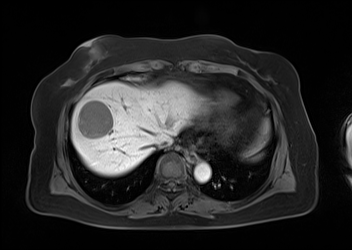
Liver MRI in the hepatobiliary phase after gadoxetic acid, axial slice.
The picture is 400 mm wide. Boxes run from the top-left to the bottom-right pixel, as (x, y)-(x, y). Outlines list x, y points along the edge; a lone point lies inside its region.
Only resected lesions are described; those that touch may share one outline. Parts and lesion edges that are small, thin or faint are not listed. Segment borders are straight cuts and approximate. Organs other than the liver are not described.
Segment 1 is seen at outline (161, 134) (166, 134) (167, 135) (171, 136) (171, 137) (172, 138) (171, 142) (169, 143) (168, 142) (166, 142) (165, 141) (162, 141) (161, 142) (157, 141) (157, 138) (158, 137) (158, 136) (159, 136). Segment 2 is seen at (153, 82)-(206, 135). Segment 4 lies at outline (111, 82) (118, 82) (135, 88) (152, 89) (155, 111) (162, 133) (155, 137) (84, 97) (93, 88). Segment 7 occupies outline (149, 148) (151, 148) (151, 150) (144, 158) (130, 169) (119, 174) (107, 175) (99, 173) (90, 167). Segment 8 lies at outline (83, 97) (153, 136) (156, 138) (156, 141) (151, 144) (148, 148) (89, 167) (76, 149) (72, 140) (73, 115) (78, 103). The liver lesion is seen at (77, 100)-(112, 139), located in segment 8, longest diameter 46 mm here, darker than the surrounding parenchyma.